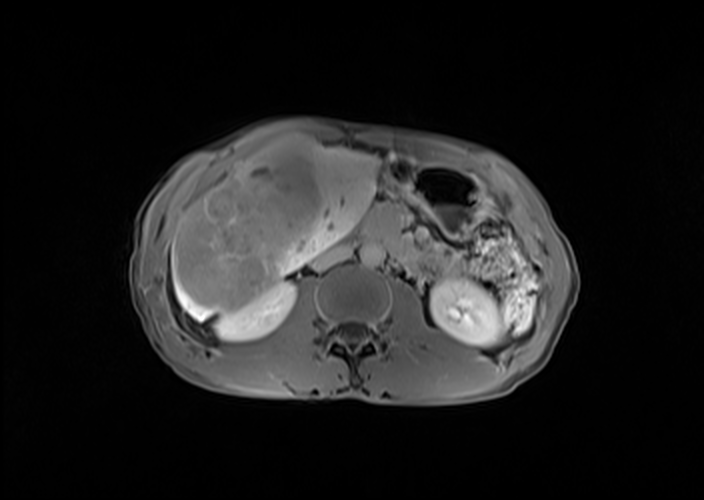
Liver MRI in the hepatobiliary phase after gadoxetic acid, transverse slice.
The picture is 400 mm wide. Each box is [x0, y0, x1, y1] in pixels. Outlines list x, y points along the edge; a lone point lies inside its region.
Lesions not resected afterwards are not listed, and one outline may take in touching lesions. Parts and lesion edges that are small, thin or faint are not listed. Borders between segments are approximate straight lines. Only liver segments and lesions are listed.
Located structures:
- Segment IV: outline 288,130 303,130 324,148 351,148 375,154 381,162 371,205 331,247 260,149
- Segment V: outline 258,148 325,240 329,246 327,251 300,263 200,193 219,184 240,158
- Segment VI: outline 198,194 305,265 264,289 237,311 214,311 207,319 196,321 180,305 174,291 172,242 178,222
- Hepatic lesion: outline 298,134 321,144 319,175 327,198 325,213 309,245 286,253 277,262 275,281 237,311 224,313 213,305 192,301 176,265 178,222 194,202 222,183 240,158; located in segments IV, V and VI; measuring 115 mm on this slice; hypointense relative to the liver